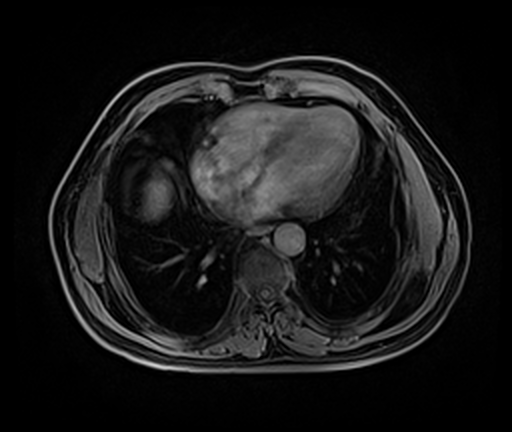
Preoperative liver MRI, hepatobiliary phase (gadoxetate), transverse slice.
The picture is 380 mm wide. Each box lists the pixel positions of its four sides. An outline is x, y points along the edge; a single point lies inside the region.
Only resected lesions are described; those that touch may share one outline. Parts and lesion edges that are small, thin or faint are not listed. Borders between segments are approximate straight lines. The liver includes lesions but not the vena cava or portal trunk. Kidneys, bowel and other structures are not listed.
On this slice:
- Liver: outline (148, 178) (159, 178) (160, 180) (163, 180) (171, 188) (173, 203) (171, 204) (169, 213) (163, 219) (148, 221) (146, 223) (146, 220) (142, 215) (142, 208) (140, 207) (140, 196) (142, 195) (142, 188)
This slice passes through no resected lesion.